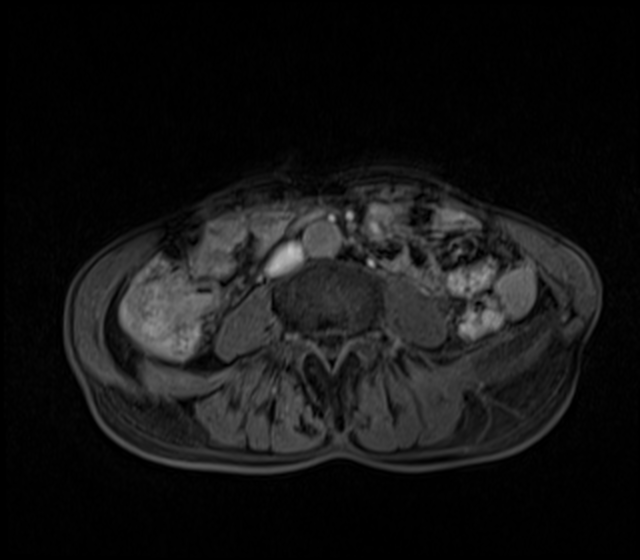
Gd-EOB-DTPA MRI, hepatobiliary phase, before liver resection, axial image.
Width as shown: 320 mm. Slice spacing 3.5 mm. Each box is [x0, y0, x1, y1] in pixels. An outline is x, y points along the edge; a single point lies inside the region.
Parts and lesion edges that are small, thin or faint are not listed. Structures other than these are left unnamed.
The right back muscle group (paraspinal) lies at outline 282,372 299,380 307,407 323,424 319,439 305,451 278,451 271,445 254,449 247,443 222,445 196,421 196,406 200,402 229,390 230,408 263,408 271,426 278,421 276,398. The left back muscle group (paraspinal) is seen at [356, 372, 461, 447].